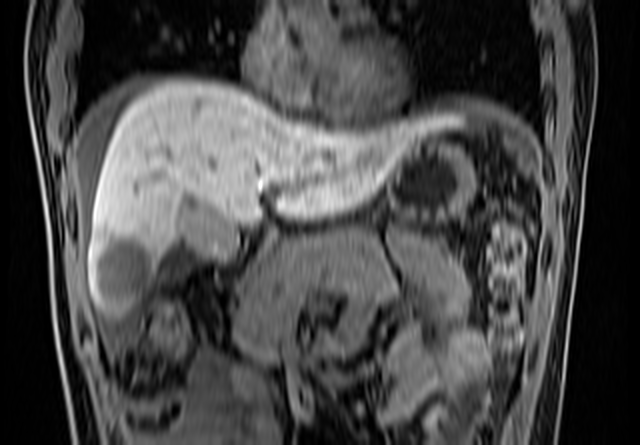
Liver MRI in the hepatobiliary phase after gadoxetic acid, coronal reformat.
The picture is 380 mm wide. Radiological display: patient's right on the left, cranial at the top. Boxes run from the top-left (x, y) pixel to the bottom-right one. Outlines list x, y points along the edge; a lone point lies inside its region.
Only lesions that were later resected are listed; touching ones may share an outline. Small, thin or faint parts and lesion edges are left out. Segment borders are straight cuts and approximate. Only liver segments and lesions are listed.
{"segment II (left lateral section, superior)": "outline 425,111 460,111 463,125 455,130 431,130 428,136 412,141 374,191 288,191 305,126 312,126 314,131 375,131 377,126 391,126 393,121 411,121", "segment III (left lateral section, inferior)": "outline 285,192 370,192 371,195 358,206 353,206 351,211 337,211 335,216 284,216 282,211 278,211 278,203", "segment IV (left medial section)": "outline 198,81 234,86 282,121 294,121 303,127 293,175 287,186 263,186 257,193 259,216 252,227 244,221 230,221 210,201 206,127 196,89", "segment V (right anterior section, inferior)": "outline 95,202 181,202 175,241 157,259 141,302 129,307 118,323 107,323 104,314 96,312 94,294 90,291 92,284 88,269", "segment VIII (right anterior section, superior)": "outline 157,81 197,81 195,89 205,127 209,201 201,201 198,196 183,196 181,201 96,201 106,153 118,122 132,102", "liver lesion": "outline 118,233 129,233 131,238 138,238 149,249 153,261 145,286 137,294 141,302 129,307 126,313 97,313 94,304 100,294 96,291 96,259 102,256 101,248 116,241; lying in segment V; measuring 51 mm on this slice; hypointense to the surrounding liver"}